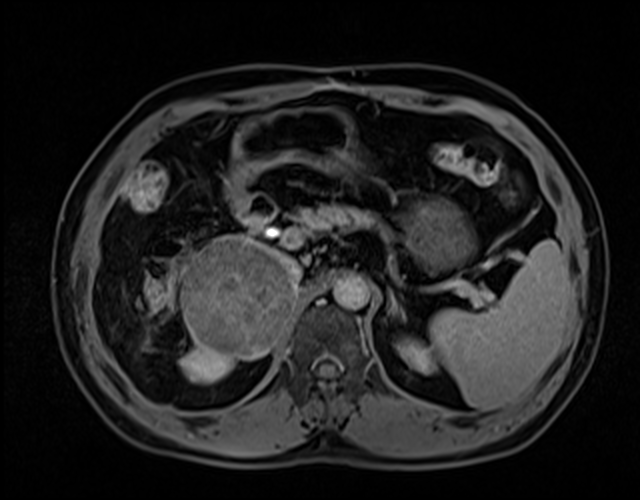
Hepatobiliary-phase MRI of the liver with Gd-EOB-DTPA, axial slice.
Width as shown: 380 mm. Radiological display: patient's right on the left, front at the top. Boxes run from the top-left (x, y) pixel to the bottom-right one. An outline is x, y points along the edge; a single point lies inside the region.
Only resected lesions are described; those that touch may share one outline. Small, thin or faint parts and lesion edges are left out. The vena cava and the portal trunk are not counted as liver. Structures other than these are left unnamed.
The spleen occupies outline 546,242 557,248 563,270 557,341 515,395 493,405 472,403 452,377 434,341 432,322 442,312 493,314 504,303 508,288 526,267 532,252. Right back muscle group (paraspinal): outline 280,390 287,390 289,399 300,406 314,398 323,404 319,427 310,427 301,441 277,451 224,451 198,433 200,426 213,426. The left back muscle group (paraspinal) lies at outline 344,394 352,404 375,394 421,410 436,428 442,424 469,428 475,437 447,453 380,455 344,435 349,415 341,423 332,417 334,398. Hepatic lesion: outline 230,236 257,242 269,250 287,268 295,286 295,311 289,325 263,353 255,357 210,351 200,345 184,323 182,280 186,270 210,242, 74 mm across on this slice.